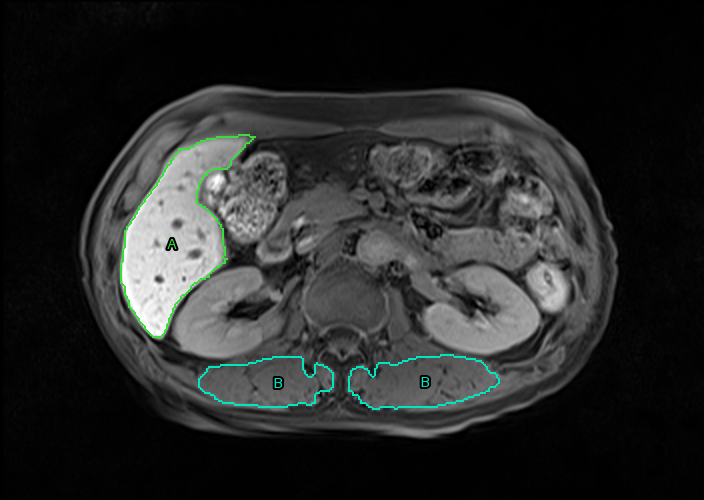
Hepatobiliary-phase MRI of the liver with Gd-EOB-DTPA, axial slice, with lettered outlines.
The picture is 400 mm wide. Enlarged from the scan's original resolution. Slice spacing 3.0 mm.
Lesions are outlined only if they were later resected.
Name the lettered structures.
A: liver
B: paraspinal muscle group